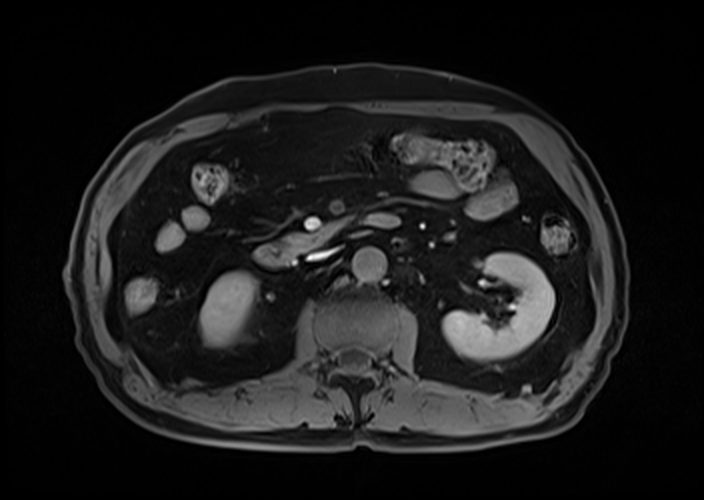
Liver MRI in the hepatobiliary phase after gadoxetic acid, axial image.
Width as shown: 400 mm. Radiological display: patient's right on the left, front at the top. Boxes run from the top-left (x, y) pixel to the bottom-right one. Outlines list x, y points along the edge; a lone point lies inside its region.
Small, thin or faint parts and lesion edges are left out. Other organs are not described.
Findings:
- Right paraspinal muscle group (erector spinae): outline 300,382 313,386 314,398 343,392 349,415 336,419 333,427 308,427 307,423 226,427 200,419 188,407 200,398 255,398
- Left paraspinal muscle group (erector spinae): outline 392,382 466,404 519,400 525,402 527,411 515,421 471,431 428,433 412,431 409,427 395,431 374,429 372,418 360,413 356,400 364,394 377,394 384,402 391,402